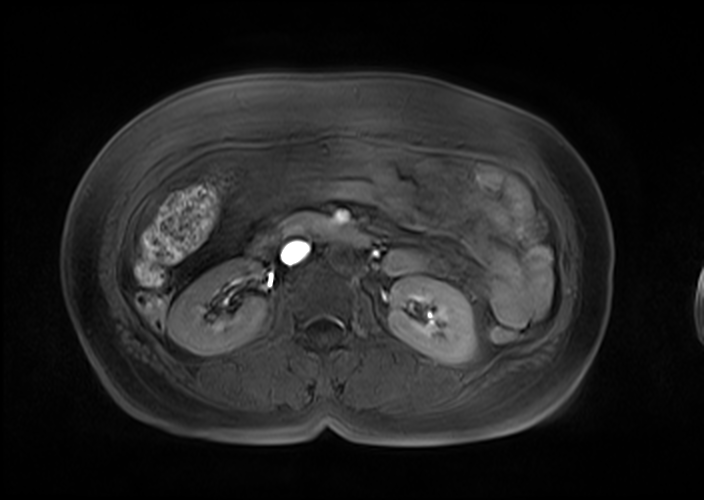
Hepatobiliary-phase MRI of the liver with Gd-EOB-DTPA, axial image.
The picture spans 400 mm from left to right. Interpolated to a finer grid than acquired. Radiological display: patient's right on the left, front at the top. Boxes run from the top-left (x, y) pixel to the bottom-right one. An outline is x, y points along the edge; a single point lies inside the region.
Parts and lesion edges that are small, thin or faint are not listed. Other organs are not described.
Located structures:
- Right back muscle group (paraspinal): outline 268,350 283,350 288,356 297,354 319,364 319,377 307,390 309,399 297,409 287,405 228,407 200,387 198,374 204,366 216,362 239,364 248,356
- Left back muscle group (paraspinal): (375, 380)